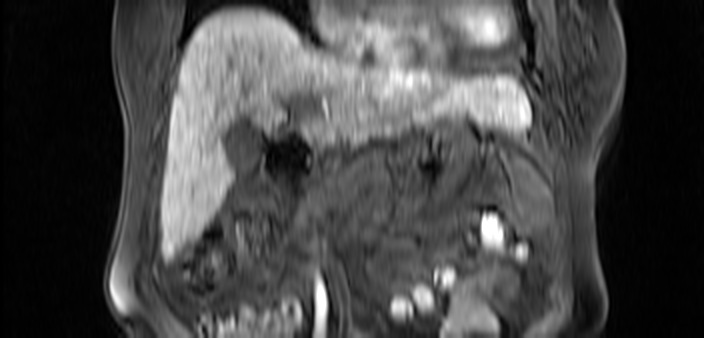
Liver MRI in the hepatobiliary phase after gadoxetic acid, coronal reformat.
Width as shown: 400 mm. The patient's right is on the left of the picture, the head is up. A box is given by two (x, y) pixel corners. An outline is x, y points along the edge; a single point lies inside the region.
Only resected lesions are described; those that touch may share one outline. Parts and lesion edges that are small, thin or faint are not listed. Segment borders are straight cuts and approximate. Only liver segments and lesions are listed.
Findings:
- Segment II: (314, 63)-(529, 110)
- Segment III: outline (324, 111) (530, 111) (531, 120) (526, 131) (497, 131) (494, 126) (481, 126) (474, 115) (425, 115) (405, 126) (398, 136) (323, 147) (302, 135) (300, 122) (307, 116) (322, 116)
- Segment IV: (236, 5)-(329, 126)
- Segment V: (162, 127)-(237, 258)
- Segment VIII: (170, 11)-(241, 126)